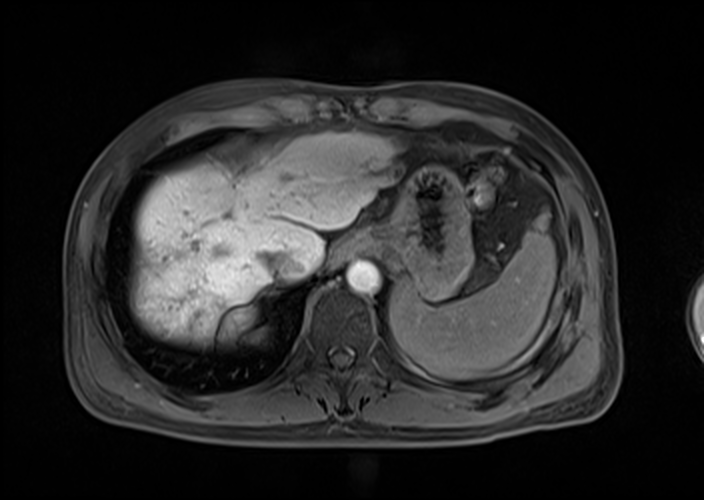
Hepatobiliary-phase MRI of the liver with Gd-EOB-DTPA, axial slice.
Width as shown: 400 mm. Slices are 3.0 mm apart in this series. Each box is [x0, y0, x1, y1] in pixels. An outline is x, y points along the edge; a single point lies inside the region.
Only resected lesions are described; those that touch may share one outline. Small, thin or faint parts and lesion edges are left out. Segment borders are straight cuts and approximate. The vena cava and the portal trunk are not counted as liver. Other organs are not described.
Liver: [134, 130, 397, 343]. Spleen: outline 532,228 545,232 553,242 555,271 545,311 519,353 481,369 444,371 426,363 402,341 392,315 398,290 411,290 415,303 430,312 479,298 504,275 506,266 522,249 524,234.